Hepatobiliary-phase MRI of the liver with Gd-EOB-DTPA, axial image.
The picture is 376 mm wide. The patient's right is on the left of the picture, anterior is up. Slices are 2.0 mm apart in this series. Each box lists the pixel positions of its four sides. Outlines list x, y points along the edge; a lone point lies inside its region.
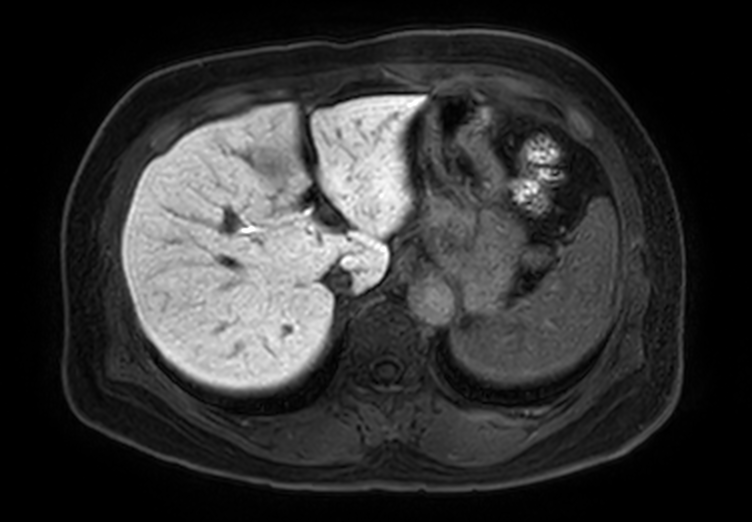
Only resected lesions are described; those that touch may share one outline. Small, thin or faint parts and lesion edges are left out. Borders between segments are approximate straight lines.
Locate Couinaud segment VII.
Outline (124, 262) (319, 278) (333, 298) (329, 327) (317, 355) (293, 377) (267, 387) (214, 385) (192, 377) (172, 363) (146, 333) (130, 293).
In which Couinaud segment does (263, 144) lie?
Couinaud segment IV.
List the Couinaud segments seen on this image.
Couinaud segments I, III, IV, VII and VIII.